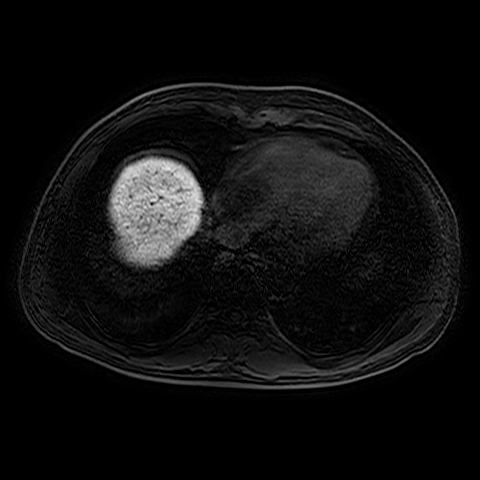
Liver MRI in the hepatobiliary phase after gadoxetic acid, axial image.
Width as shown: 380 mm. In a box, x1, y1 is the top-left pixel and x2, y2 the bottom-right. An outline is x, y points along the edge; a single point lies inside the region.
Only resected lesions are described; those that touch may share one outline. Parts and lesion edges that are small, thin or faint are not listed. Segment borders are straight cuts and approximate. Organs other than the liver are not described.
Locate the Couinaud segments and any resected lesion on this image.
Couinaud segment IV lies at outline 151,158 173,161 189,171 197,183 201,194 201,203 198,208 137,163. Couinaud segment VII is seen at outline 191,231 182,242 161,259 154,262 139,262 130,259 123,245 123,243. Couinaud segment VIII is seen at outline 135,164 198,209 198,222 192,231 122,243 111,215 111,195 122,172.
No lesion that was later resected is cut by this slice.